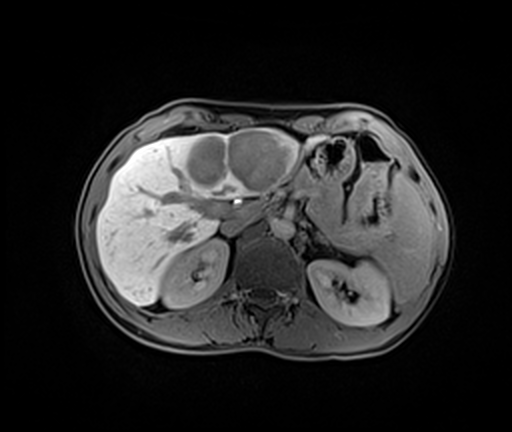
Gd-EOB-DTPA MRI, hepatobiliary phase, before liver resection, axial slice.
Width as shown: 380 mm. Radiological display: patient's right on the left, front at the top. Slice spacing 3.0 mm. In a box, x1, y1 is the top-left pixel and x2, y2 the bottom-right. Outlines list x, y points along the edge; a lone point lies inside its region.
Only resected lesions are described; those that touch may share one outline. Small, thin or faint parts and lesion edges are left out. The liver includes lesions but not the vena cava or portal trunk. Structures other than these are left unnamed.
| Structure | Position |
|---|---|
| liver | outline 238,130 271,130 297,144 285,179 267,191 233,197 223,191 212,191 209,197 194,197 187,191 170,193 170,202 187,204 204,220 215,222 215,231 169,260 151,303 138,305 126,299 106,273 98,251 98,218 112,178 136,150 148,144 182,136 229,136 |
| spleen | outline 396,172 407,176 413,184 419,197 427,204 433,224 433,267 429,270 421,289 405,305 398,303 394,291 394,278 372,259 372,252 376,248 385,246 398,237 392,193 392,180 |
| right paraspinal muscle group | outline 230,306 233,308 234,318 241,316 244,320 253,320 257,324 255,341 196,343 171,333 162,333 152,325 154,320 172,318 193,322 218,308 |
| left paraspinal muscle group | outline 298,314 333,326 338,332 377,332 377,335 371,341 345,351 276,347 274,336 268,337 266,333 266,322 273,320 278,326 283,322 289,328 |
| liver lesion | outline 238,130 269,130 279,134 287,147 291,148 291,161 281,179 265,191 248,191 230,171 223,181 218,181 211,189 198,185 186,165 192,146 202,136 219,136 225,140; measuring 80 mm on this slice; darker than the surrounding parenchyma |